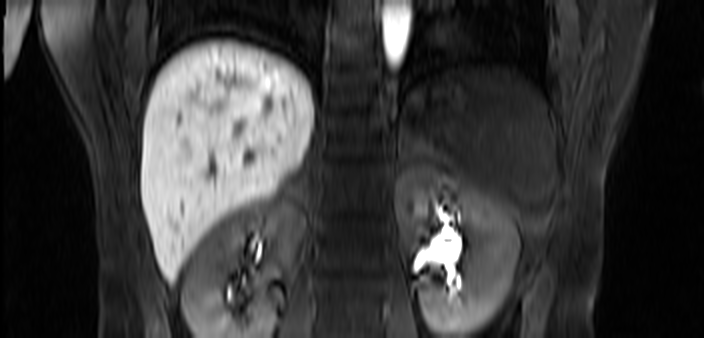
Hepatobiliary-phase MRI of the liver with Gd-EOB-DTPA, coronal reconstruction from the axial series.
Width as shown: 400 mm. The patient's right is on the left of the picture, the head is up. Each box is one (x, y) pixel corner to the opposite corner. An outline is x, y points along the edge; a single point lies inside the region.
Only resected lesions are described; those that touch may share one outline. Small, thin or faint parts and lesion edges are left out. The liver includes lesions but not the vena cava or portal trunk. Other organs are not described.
Anatomy and findings:
- Liver: outline 219,37 248,42 251,48 269,48 277,58 286,58 300,69 315,107 315,125 301,167 287,175 277,194 258,205 229,210 222,221 203,233 177,270 175,283 169,284 160,273 140,199 144,117 156,80 174,54 180,48 192,48 195,42 216,42
- Spleen: outline 481,79 514,79 535,91 553,138 551,188 544,205 529,205 512,189 484,178 504,170 477,168 484,154 468,149 494,148 495,142 460,141 474,135 472,117 480,104 474,85
This slice passes through no resected lesion.